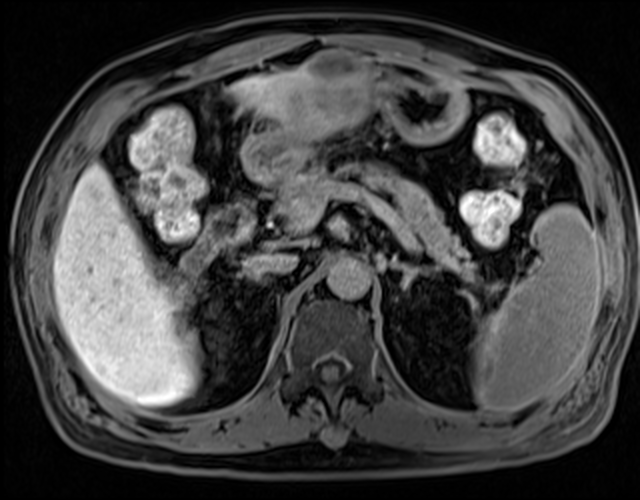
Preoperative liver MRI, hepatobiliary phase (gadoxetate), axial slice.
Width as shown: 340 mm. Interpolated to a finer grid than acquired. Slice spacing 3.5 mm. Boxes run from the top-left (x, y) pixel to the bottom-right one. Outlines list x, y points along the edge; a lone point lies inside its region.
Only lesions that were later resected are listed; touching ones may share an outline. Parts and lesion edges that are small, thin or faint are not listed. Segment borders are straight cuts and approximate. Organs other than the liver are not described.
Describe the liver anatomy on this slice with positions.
Couinaud segment III occupies (226, 48) to (377, 135). Couinaud segment V is seen at outline 94,162 99,162 109,176 155,265 177,278 181,285 92,279 58,275 54,271 72,194 84,170. Couinaud segment VI occupies (56, 274) to (203, 407). The liver lesion occupies (306, 52) to (359, 81), in Couinaud segment III, 29 mm across on this slice, darker than the surrounding parenchyma.